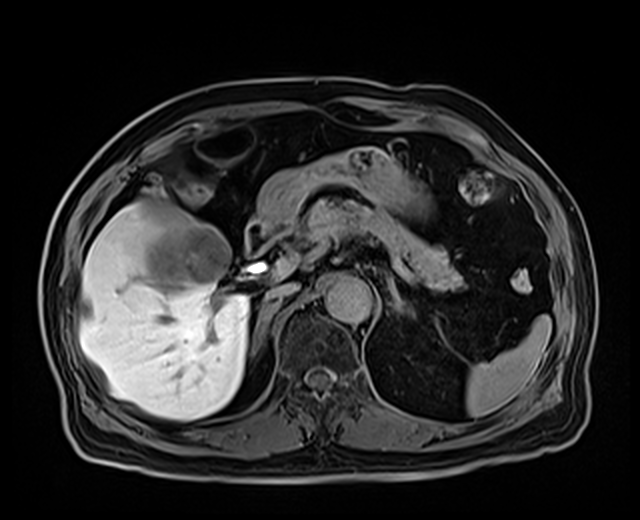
Liver MRI in the hepatobiliary phase after gadoxetic acid, axial image.
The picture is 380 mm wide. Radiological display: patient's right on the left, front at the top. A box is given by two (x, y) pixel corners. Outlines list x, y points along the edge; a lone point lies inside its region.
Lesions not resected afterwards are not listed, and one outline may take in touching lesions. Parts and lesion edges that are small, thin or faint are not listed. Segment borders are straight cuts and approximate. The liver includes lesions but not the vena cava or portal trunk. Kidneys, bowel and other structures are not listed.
Findings:
- Liver: outline (140, 196) (163, 198) (186, 216) (219, 230) (231, 246) (231, 261) (217, 286) (217, 293) (229, 296) (239, 292) (247, 296) (247, 363) (241, 385) (217, 413) (203, 419) (156, 419) (137, 403) (112, 397) (106, 374) (80, 349) (78, 314) (84, 258) (112, 214)
- Spleen: outline (540, 316) (547, 318) (547, 339) (529, 377) (507, 401) (481, 415) (472, 415) (470, 384) (474, 370) (478, 366) (491, 366) (498, 358) (517, 352) (532, 335) (534, 322)
- Lesion: outline (192, 226) (211, 226) (225, 236) (229, 248) (227, 263) (211, 281) (204, 281) (181, 293) (164, 293) (148, 275) (146, 260) (150, 246) (174, 230); lying in S5; measuring 52 mm on this slice; hypointense relative to the liver